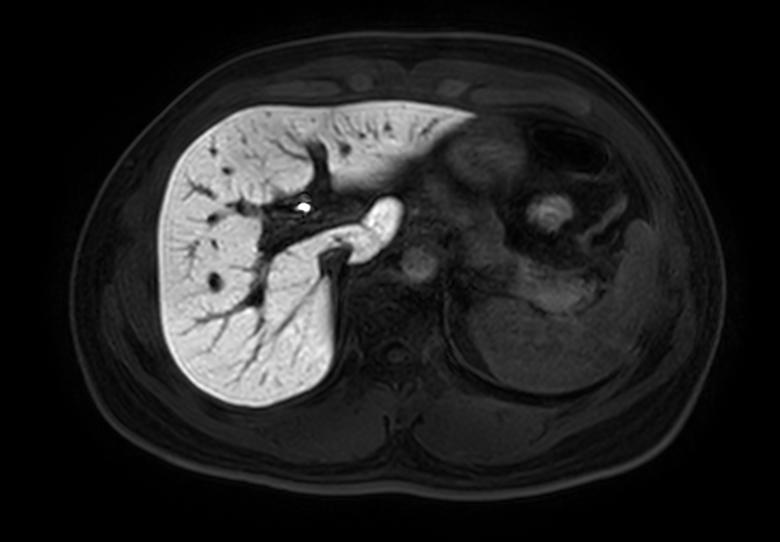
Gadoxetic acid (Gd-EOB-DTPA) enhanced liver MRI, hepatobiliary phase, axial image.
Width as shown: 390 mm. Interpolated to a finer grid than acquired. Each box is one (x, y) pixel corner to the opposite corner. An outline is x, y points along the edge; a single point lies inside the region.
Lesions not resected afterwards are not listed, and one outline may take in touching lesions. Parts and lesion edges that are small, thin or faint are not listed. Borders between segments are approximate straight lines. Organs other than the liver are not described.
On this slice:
- Segment I: (374, 236)
- Segment III: (363, 142)
- Segment IV: (265, 142)
- Segment V: (203, 235)
- Segment VI: (254, 341)
No lesion that was later resected is cut by this slice.